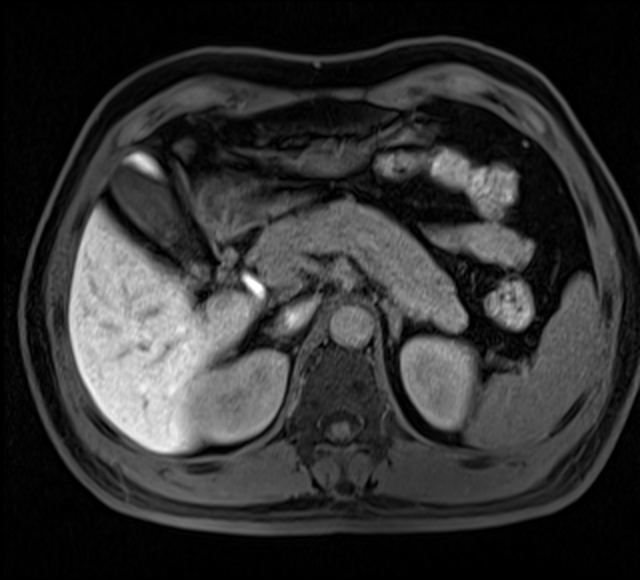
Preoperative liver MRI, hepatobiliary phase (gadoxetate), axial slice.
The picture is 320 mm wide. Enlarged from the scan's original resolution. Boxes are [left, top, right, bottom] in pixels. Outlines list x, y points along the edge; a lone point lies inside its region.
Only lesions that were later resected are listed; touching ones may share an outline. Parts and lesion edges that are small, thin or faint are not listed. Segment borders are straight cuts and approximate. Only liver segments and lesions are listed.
Segment V (right anterior section, inferior) is seen at (123, 312). Segment VI (right posterior section, inferior) lies at (149, 402).
This slice passes through no resected lesion.